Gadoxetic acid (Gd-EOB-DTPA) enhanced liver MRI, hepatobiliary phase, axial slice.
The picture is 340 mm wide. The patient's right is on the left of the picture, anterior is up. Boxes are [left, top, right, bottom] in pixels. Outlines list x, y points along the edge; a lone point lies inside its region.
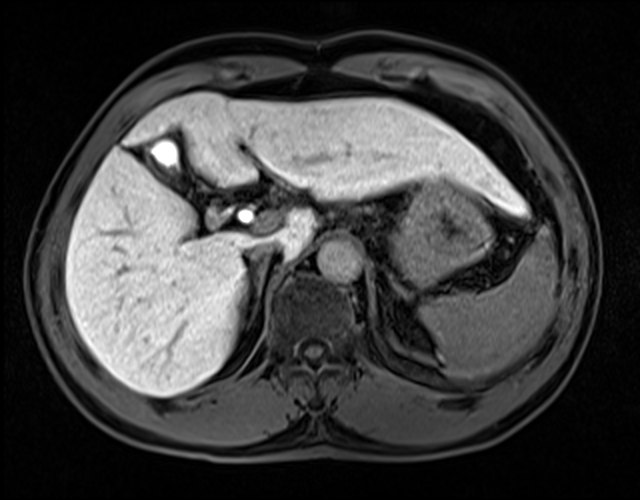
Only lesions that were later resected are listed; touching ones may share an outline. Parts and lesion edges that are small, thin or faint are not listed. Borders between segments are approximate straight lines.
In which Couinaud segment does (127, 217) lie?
S5.
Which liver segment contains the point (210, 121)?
S4.
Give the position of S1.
Outline 294,210 309,210 315,216 315,229 307,245 293,259 286,259 282,246 272,236 284,227.
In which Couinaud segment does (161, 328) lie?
S6.
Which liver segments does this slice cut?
S1, S3, S4, S5 and S6.